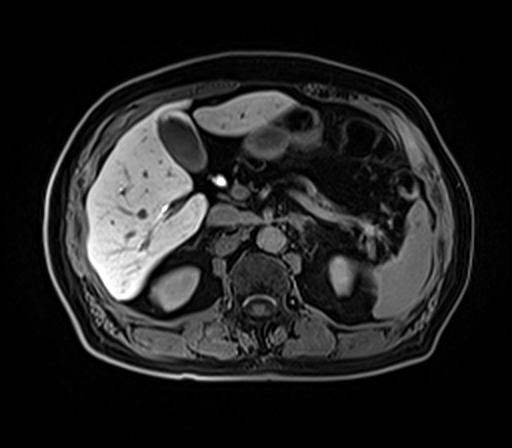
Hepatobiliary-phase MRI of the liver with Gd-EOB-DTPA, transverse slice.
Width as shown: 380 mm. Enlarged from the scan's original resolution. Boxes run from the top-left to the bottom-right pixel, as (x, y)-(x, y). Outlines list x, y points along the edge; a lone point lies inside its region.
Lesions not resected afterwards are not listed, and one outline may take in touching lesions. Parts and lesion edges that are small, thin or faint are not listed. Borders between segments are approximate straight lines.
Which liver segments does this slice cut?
Segments 3, 5 and 6.
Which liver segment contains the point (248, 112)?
Segment 3.
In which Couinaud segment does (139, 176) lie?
Segment 5.